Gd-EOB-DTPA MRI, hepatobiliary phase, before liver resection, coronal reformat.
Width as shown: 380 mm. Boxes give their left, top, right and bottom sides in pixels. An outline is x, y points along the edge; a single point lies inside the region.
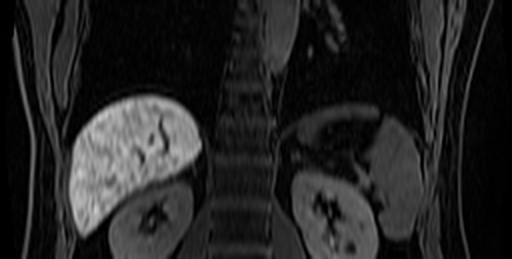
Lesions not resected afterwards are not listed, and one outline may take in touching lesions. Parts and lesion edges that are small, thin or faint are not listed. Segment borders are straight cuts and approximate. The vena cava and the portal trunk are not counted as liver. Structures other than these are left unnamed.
The liver lies at outline (127, 97) (166, 97) (180, 105) (197, 126) (199, 148) (193, 160) (183, 165) (176, 173) (171, 173) (160, 181) (149, 181) (139, 189) (133, 189) (131, 193) (121, 197) (88, 234) (81, 234) (70, 201) (70, 175) (76, 138) (97, 113) (101, 113) (107, 105) (115, 105) (117, 101) (124, 101). The spleen lies at outline (331, 105) (370, 105) (377, 116) (372, 112) (353, 112) (351, 116) (325, 116) (311, 144) (301, 141) (298, 136) (300, 122) (305, 121) (311, 113) (317, 113) (319, 109) (329, 109) and outline (385, 117) (394, 117) (405, 126) (419, 154) (421, 197) (406, 238) (391, 238) (384, 229) (382, 215) (388, 195) (384, 189) (376, 189) (378, 183) (372, 176) (372, 159).